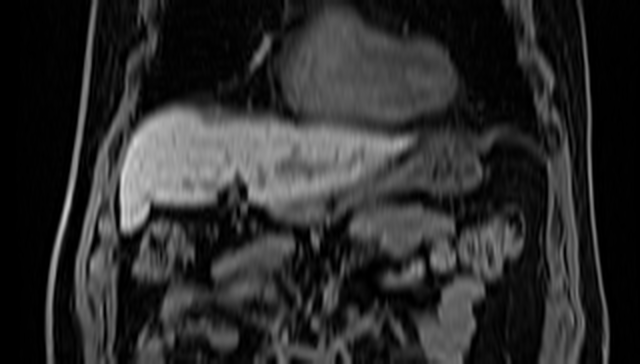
Gadoxetic acid (Gd-EOB-DTPA) enhanced liver MRI, hepatobiliary phase, coronal reconstruction from the axial series.
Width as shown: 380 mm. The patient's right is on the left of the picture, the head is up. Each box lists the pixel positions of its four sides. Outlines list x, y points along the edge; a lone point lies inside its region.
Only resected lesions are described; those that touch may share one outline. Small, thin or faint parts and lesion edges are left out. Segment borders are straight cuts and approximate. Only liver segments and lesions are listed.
{"segment 2": "outline (285, 126) (358, 126) (360, 131) (386, 131) (389, 137) (411, 137) (411, 140) (402, 151) (381, 161) (374, 171) (367, 171) (356, 181) (245, 181) (244, 177) (250, 177) (255, 167) (274, 155)", "segment 3": "left=248, top=182, right=353, bottom=206", "segment 4": "left=120, top=106, right=283, bottom=226"}
This slice passes through no resected lesion.